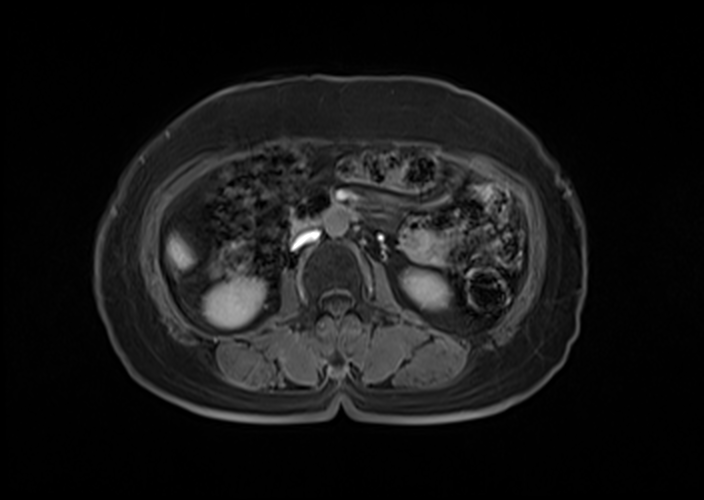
Gd-EOB-DTPA MRI, hepatobiliary phase, before liver resection, axial slice.
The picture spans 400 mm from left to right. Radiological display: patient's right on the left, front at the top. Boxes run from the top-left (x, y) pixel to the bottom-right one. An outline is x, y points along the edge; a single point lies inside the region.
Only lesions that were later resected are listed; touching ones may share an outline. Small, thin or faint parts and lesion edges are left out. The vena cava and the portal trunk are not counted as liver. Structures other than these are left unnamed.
{"liver": "outline 170,230 179,232 181,234 181,239 191,250 191,259 193,260 191,265 188,265 187,267 176,267 174,260 168,255 168,238 170,237", "right paraspinal musculature": "outline 284,326 300,334 325,332 329,336 331,347 315,383 304,385 294,381 277,357 273,367 281,379 271,387 238,383 222,369 218,352 224,344 245,344", "left paraspinal musculature": "outline 400,324 429,334 429,339 419,344 422,348 438,338 453,342 463,354 461,367 441,383 396,383 399,369 383,381 366,381 348,347 350,330 373,332"}
No lesion that was later resected is cut by this slice.